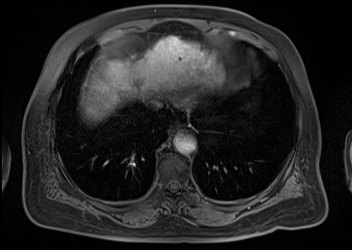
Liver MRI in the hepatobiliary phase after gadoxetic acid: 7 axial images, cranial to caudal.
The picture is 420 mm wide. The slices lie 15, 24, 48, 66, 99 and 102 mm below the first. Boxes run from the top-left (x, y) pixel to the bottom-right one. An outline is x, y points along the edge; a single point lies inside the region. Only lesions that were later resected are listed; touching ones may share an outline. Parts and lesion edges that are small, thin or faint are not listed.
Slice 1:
Shows the liver.
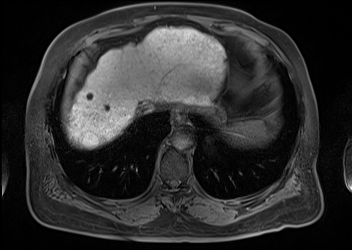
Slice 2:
Shows the liver. Focal liver lesion at (82, 132) to (98, 149), measuring 22 mm on this slice.
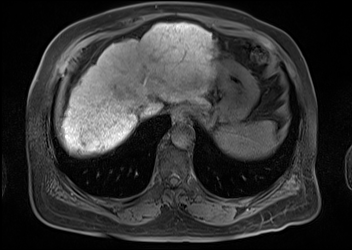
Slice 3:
Shows the liver. Focal liver lesion at (79, 131) to (99, 151), longest diameter 26 mm here.
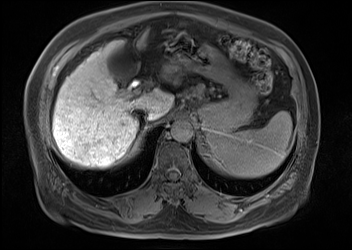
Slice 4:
Shows the liver.
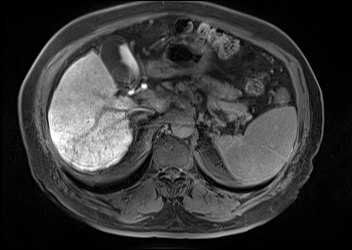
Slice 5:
Shows the liver.
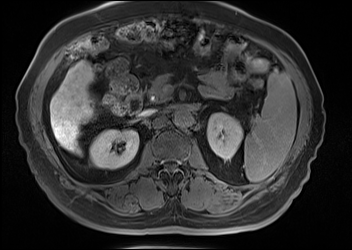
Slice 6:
Shows the liver.
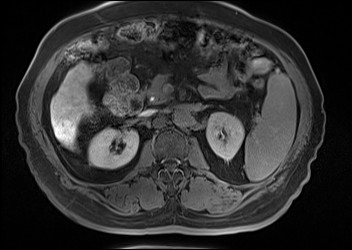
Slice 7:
Shows the liver.
Impression: focal liver lesion, up to 26 mm across; later resected. Histology of the resected specimen: hepatocellular carcinoma. Pathology of the surrounding liver: fibrosis or cirrhosis.